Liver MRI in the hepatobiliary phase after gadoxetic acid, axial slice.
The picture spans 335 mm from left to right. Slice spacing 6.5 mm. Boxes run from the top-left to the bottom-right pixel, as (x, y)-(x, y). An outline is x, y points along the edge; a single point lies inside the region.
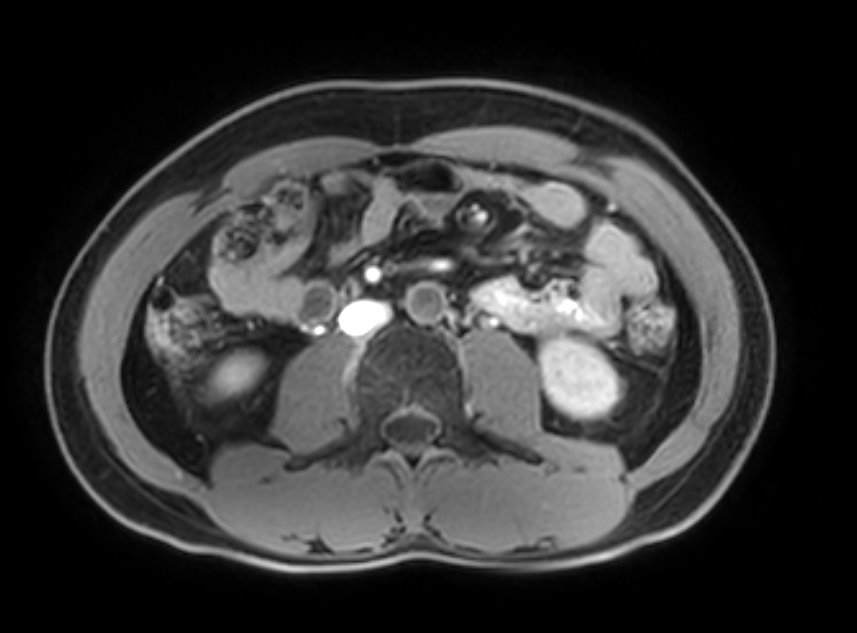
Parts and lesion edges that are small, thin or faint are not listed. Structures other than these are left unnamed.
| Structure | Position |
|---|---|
| right back muscle group (paraspinal) | (208, 471)-(395, 551) |
| left back muscle group (paraspinal) | (421, 454)-(624, 550) |